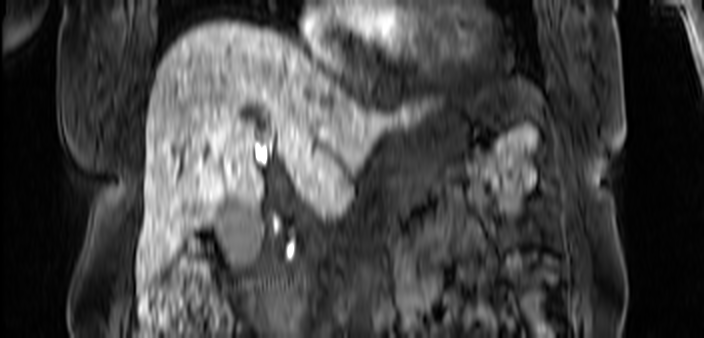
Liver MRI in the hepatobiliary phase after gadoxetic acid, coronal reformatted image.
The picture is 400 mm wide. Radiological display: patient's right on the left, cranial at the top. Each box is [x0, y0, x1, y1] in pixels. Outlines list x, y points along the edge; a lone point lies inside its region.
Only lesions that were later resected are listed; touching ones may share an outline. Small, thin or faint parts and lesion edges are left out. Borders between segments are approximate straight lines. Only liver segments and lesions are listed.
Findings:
- Segment I (caudate lobe): outline 323,142 333,149 339,167 349,170 345,178 355,191 351,204 336,221 320,220 302,196 296,194 290,170 286,167 286,164 304,164 307,158 313,158 314,148
- Segment II (left lateral section, superior): outline 329,79 356,95 369,111 396,111 403,100 444,100 445,104 416,126 391,126 371,152 335,153 324,141 332,120 324,107 334,98 326,88
- Segment III (left lateral section, inferior): outline 337,153 371,153 365,167 359,170 354,184 351,184 350,180 346,178 350,170 341,168 336,162
- Segment IV (left medial section): outline 239,21 276,26 329,75 325,88 333,98 323,109 331,120 304,163 267,163 258,157 258,143 272,138 260,96 246,88 248,78 234,72 244,56 243,47 232,46
- Segment V (right anterior section, inferior): outline 144,164 259,164 265,188 256,210 249,210 230,194 219,200 213,215 205,217 207,225 187,237 181,252 161,263 159,273 137,295 136,249 144,220
- Segment VIII (right anterior section, superior): outline 225,16 237,22 231,46 243,48 233,72 237,79 248,79 245,88 259,96 271,138 255,149 265,162 144,163 146,112 158,59 189,26